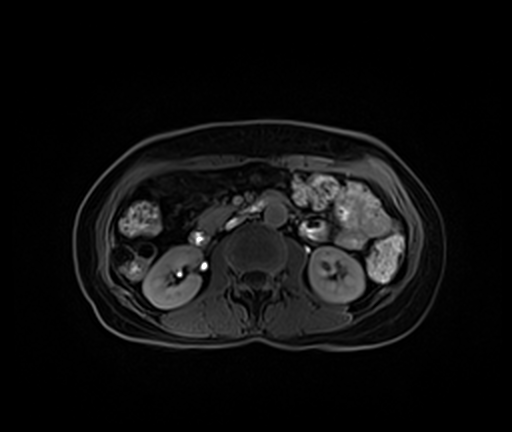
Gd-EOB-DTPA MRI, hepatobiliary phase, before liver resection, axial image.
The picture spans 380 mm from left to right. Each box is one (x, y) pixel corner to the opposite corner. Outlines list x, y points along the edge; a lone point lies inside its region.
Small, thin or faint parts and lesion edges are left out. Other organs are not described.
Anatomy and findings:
- Right paraspinal muscle group: outline 214,298 225,298 234,304 241,304 247,312 247,327 242,327 237,335 178,335 164,327 162,316 165,316 166,312 173,312 192,304 203,304 206,300
- Left paraspinal muscle group: outline 286,298 305,300 316,310 321,308 332,312 349,312 351,321 339,329 321,333 304,331 292,333 289,337 278,337 262,323 262,320 270,304